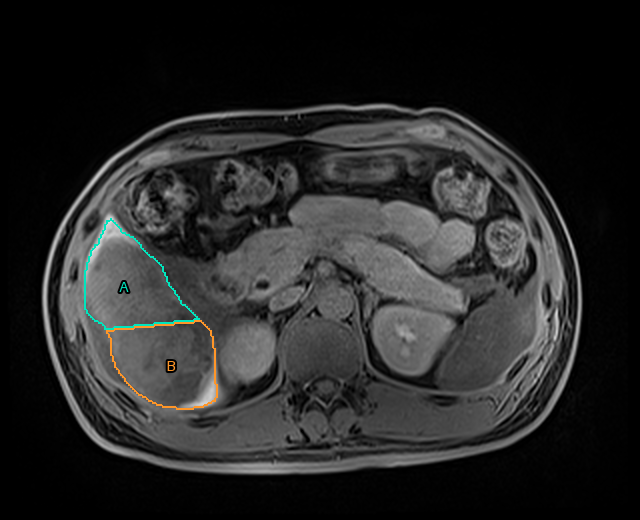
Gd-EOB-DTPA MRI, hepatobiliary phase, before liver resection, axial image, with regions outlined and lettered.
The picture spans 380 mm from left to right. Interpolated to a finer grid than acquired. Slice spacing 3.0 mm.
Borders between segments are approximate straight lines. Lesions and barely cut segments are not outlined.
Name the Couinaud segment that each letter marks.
A: Couinaud segment V
B: Couinaud segment VI